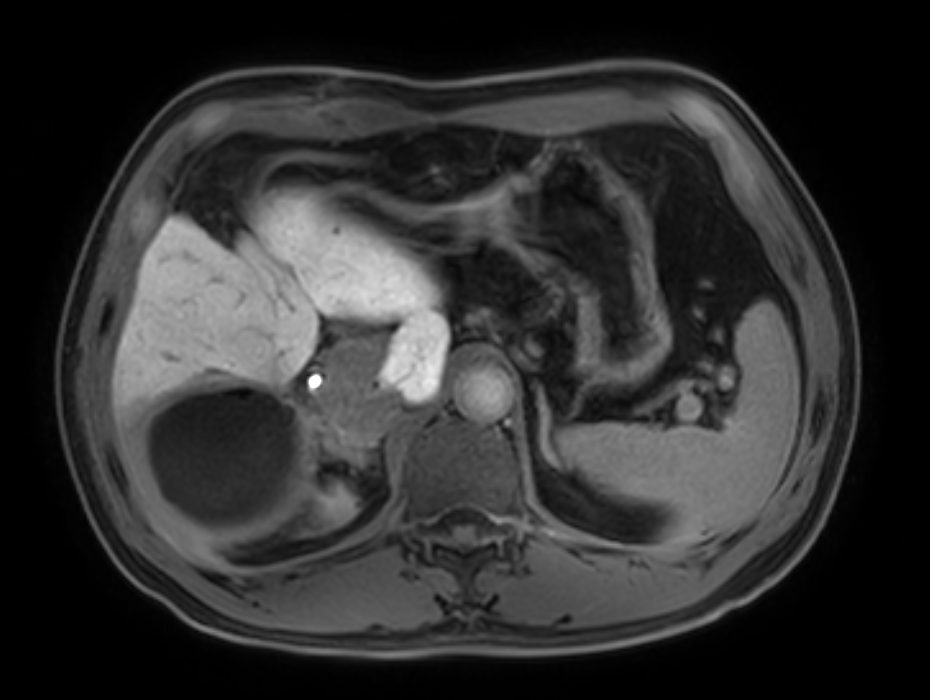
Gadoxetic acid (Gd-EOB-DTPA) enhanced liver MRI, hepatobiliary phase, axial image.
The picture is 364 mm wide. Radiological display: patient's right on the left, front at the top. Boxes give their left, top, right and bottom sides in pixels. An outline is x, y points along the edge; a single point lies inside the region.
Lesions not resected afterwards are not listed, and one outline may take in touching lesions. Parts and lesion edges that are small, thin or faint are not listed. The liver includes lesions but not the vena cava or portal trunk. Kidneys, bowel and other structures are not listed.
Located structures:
- Liver: left=115, top=188, right=449, bottom=539
- Spleen: outline (763, 298) (777, 307) (794, 345) (798, 404) (778, 477) (747, 516) (720, 528) (678, 528) (657, 504) (604, 493) (558, 452) (556, 436) (564, 426) (622, 424) (670, 432) (693, 423) (720, 432) (744, 376) (736, 361) (736, 327)
- Right paraspinal muscle group (erector spinae): left=243, top=548, right=461, bottom=629
- Left paraspinal muscle group (erector spinae): left=474, top=540, right=700, bottom=622
- Hepatic lesion: left=148, top=388, right=305, bottom=534; measuring 64 mm on this slice; darker than the surrounding parenchyma